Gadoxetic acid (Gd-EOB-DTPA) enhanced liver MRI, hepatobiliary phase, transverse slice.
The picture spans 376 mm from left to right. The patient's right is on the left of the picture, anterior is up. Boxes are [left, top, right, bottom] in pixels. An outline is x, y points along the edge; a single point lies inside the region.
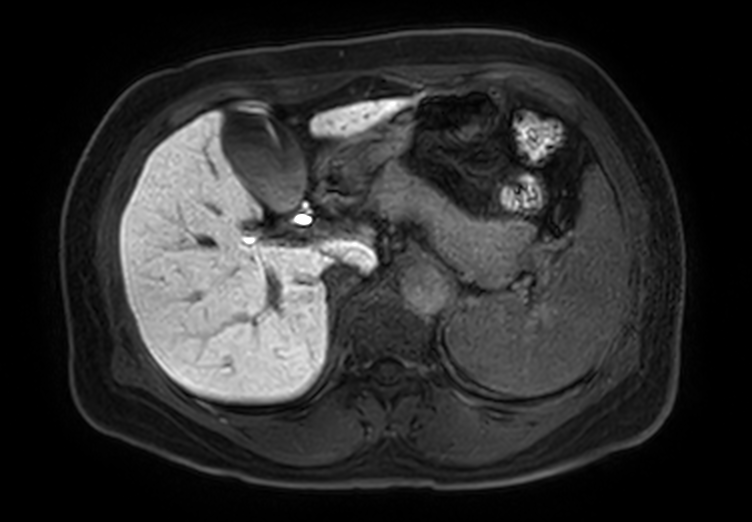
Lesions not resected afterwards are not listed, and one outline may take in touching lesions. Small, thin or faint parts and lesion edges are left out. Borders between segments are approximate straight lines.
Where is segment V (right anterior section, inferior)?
Outline 206,114 219,128 219,145 231,171 259,208 259,213 243,224 245,243 315,248 325,260 317,279 124,271 120,224 150,154 172,134.
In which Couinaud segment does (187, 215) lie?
Segment V (right anterior section, inferior).
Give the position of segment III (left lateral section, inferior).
Outline 374,100 403,100 405,103 369,127 351,135 318,135 310,127 314,116 322,112.
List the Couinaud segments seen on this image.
Segments I, III, V and VI.
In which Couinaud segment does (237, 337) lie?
Segment VI (right posterior section, inferior).